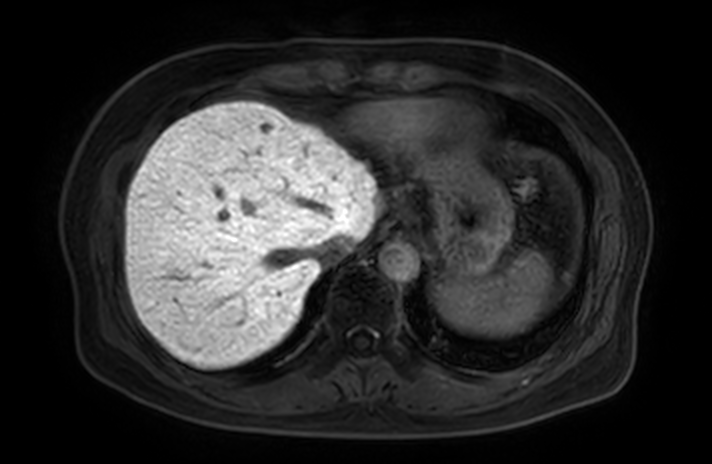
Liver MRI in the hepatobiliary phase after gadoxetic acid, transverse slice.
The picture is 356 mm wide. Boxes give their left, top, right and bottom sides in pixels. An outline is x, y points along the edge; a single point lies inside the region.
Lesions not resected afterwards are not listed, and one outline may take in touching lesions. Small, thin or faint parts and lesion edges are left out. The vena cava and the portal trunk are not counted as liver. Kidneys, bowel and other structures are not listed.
Located structures:
- Liver: outline (228, 102) (265, 104) (290, 120) (321, 132) (371, 176) (377, 209) (365, 237) (354, 239) (336, 231) (305, 251) (293, 252) (315, 260) (319, 271) (305, 290) (297, 319) (277, 343) (233, 365) (200, 367) (180, 359) (162, 345) (142, 323) (134, 307) (126, 269) (126, 202) (146, 154) (170, 126) (200, 110)
- Spleen: outline (526, 252) (535, 252) (547, 262) (549, 289) (541, 311) (519, 329) (470, 329) (469, 325) (448, 319) (436, 305) (436, 288) (469, 288) (470, 284) (489, 282) (490, 278) (511, 270) (514, 260)
No resected lesion lies on this slice.